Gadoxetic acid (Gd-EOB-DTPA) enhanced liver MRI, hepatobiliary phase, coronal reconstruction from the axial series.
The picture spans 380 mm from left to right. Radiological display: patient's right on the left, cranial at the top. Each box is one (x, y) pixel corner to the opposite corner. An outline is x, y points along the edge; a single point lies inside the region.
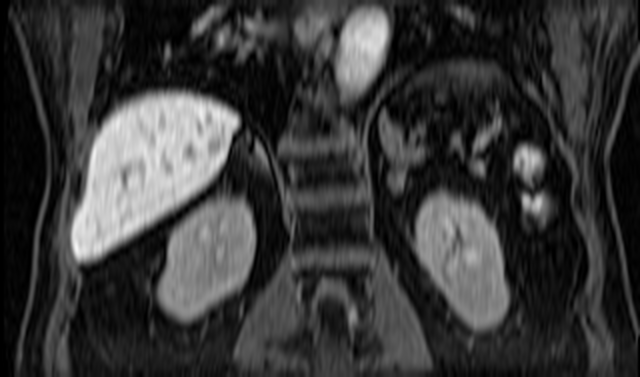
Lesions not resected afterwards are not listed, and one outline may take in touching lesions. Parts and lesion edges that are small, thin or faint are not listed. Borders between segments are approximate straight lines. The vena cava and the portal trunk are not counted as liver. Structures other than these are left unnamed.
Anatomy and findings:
- Liver: outline 153,94 188,94 191,100 216,100 219,106 236,112 239,128 227,163 211,187 197,193 180,211 163,217 152,229 143,229 98,264 77,264 78,254 72,251 72,225 82,204 96,136 104,134 104,119 117,106 134,106 137,100 150,100
- Spleen: outline 385,112 387,122 397,125 397,134 403,136 403,145 416,147 421,154 418,164 397,164 394,158 388,157 388,148 384,145 382,131 378,128
No resected lesion lies on this slice.